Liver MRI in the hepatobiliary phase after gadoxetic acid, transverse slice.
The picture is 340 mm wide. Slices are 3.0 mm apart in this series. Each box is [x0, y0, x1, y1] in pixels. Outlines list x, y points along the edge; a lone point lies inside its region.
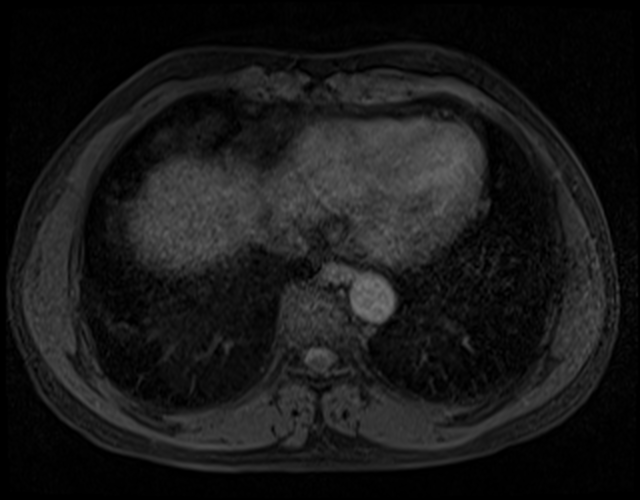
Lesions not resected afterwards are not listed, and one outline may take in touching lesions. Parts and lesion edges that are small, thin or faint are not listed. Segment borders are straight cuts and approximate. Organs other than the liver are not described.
Anatomy and findings:
- Segment IV: outline 180,170 201,170 202,172 223,174 224,176 231,178 243,190 243,205 245,206 245,213
- Segment VIII: outline 176,170 245,214 243,231 227,249 181,265 148,255 136,235 138,206 150,184 158,176